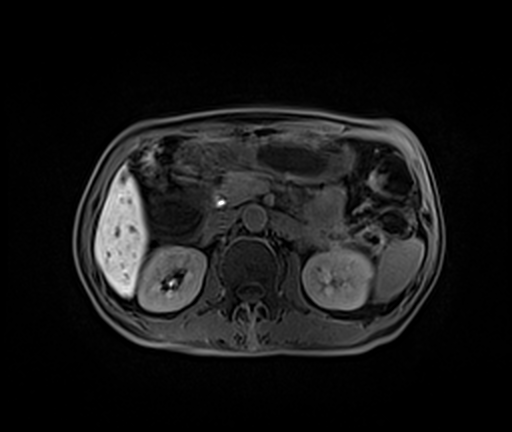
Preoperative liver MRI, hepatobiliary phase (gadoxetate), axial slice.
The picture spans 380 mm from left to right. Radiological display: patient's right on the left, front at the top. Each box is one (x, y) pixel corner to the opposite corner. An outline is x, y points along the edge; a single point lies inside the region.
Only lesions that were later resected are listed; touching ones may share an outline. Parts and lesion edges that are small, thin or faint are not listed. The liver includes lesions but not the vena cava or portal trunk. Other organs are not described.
The liver occupies outline 124,162 139,186 141,225 145,230 145,239 141,240 137,277 133,284 133,299 120,295 112,285 98,263 98,246 94,243 94,232 98,229 100,214 110,191 110,182. The spleen occupies outline 410,238 419,238 423,242 423,255 413,268 407,283 395,295 382,299 376,295 380,260 390,246. The right paraspinal muscle group (erector spinae) is seen at outline 210,308 215,308 230,322 237,322 238,320 247,322 249,324 247,337 243,339 168,339 153,327 150,327 150,322 177,322 181,324 186,318 201,316. The left paraspinal muscle group (erector spinae) is seen at outline 284,312 315,314 334,322 359,322 361,333 353,341 337,343 272,343 262,337 258,331 258,324 262,320 279,322.
No lesion that was later resected is cut by this slice.